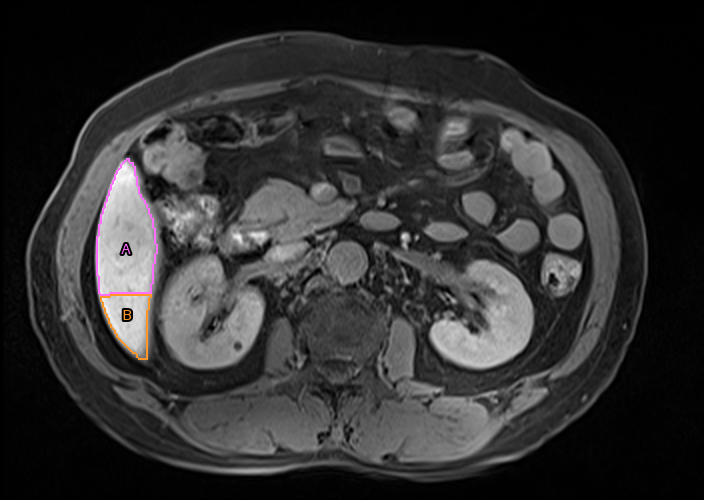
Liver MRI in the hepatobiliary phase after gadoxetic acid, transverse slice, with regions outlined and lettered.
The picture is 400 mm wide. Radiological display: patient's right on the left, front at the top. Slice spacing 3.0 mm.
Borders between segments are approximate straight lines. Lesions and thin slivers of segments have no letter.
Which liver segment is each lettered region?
A: segment V (right anterior section, inferior)
B: segment VI (right posterior section, inferior)